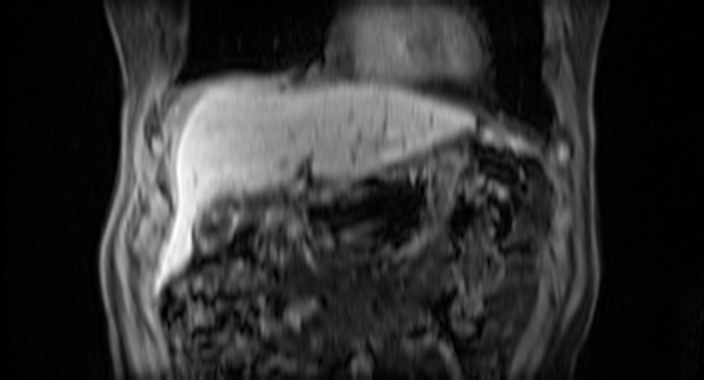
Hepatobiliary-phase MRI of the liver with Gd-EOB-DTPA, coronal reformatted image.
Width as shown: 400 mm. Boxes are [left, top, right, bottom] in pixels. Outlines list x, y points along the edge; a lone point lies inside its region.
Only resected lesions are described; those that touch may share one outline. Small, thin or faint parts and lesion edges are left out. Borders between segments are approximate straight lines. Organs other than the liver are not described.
Segment 2 is seen at outline 393,84 402,84 405,90 414,90 417,95 448,100 451,106 463,106 473,117 471,125 454,136 445,136 443,141 341,142 341,137 348,137 351,132 368,127 371,121 392,114. Segment 3 lies at outline 323,142 431,143 431,146 423,147 420,152 409,152 406,157 399,157 396,163 384,163 372,173 363,173 361,178 320,178 314,172 312,159 314,149 320,148. Segment 4 lies at outline 221,79 272,79 279,90 390,84 391,114 339,141 323,141 312,158 299,164 290,184 221,189 218,194 214,138 184,128 204,85. Segment 5 is seen at outline 179,153 211,153 217,159 217,194 210,200 202,200 197,207 191,223 189,257 175,273 165,273 161,279 162,254 176,220 176,159. Segment 8 occupies outline 183,132 198,132 201,137 212,137 213,146 211,152 180,152 180,138.